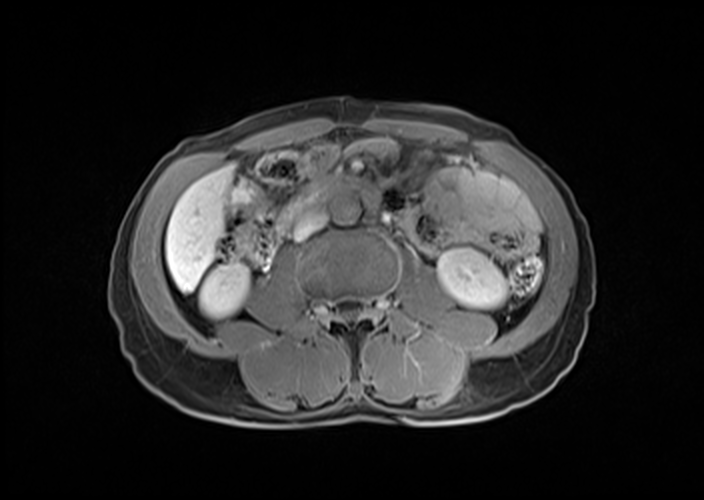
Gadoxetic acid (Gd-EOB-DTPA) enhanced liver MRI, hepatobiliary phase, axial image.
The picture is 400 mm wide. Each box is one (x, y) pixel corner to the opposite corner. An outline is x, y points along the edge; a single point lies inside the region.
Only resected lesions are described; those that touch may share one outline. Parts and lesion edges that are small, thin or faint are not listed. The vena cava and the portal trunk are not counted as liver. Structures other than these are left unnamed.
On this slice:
- Liver: (166, 164) to (237, 293)
- Right paraspinal musculature: (242, 340) to (345, 407)
- Left paraspinal musculature: (362, 334) to (463, 405)
No resected lesion lies on this slice.